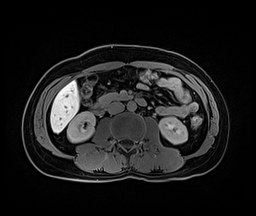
Liver MRI in the hepatobiliary phase after gadoxetic acid, transverse slice.
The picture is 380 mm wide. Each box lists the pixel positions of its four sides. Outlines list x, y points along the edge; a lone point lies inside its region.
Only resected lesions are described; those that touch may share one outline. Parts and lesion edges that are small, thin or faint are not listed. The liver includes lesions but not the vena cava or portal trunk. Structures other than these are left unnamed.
Liver: outline (73, 81) (75, 82) (78, 97) (77, 110) (60, 131) (55, 132) (52, 128) (50, 118) (54, 100) (58, 93). Right back muscle group (paraspinal): outline (95, 150) (122, 154) (125, 157) (126, 166) (122, 166) (117, 172) (108, 172) (103, 170) (101, 167) (92, 171) (87, 171) (75, 164) (74, 159) (77, 156) (91, 153). The left back muscle group (paraspinal) lies at outline (162, 152) (167, 152) (182, 158) (183, 163) (173, 171) (164, 171) (162, 169) (158, 168) (152, 168) (149, 172) (139, 172) (134, 167) (128, 164) (132, 154) (141, 156) (144, 153) (152, 154).
This slice passes through no resected lesion.